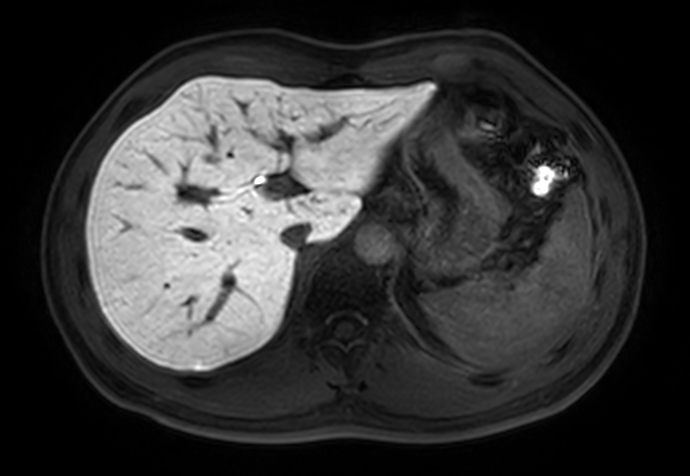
Gadoxetic acid (Gd-EOB-DTPA) enhanced liver MRI, hepatobiliary phase, transverse slice.
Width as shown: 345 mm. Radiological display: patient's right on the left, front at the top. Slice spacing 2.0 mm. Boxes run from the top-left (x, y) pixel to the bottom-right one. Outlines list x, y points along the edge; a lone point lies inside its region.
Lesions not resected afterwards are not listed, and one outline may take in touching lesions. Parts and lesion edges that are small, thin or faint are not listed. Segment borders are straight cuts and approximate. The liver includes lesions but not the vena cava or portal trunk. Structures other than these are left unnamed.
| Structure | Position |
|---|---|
| liver | outline 206,76 267,80 282,88 310,90 387,90 418,84 431,84 433,89 383,146 369,181 355,192 357,213 337,235 312,241 303,223 288,225 279,234 293,252 293,271 271,337 221,365 176,369 136,351 106,317 90,273 86,220 98,170 116,140 184,84 |
| spleen | outline 574,186 585,190 591,224 591,269 579,307 543,347 519,359 497,363 468,359 444,337 426,309 426,298 444,290 507,290 525,280 544,261 552,226 562,219 564,202 |